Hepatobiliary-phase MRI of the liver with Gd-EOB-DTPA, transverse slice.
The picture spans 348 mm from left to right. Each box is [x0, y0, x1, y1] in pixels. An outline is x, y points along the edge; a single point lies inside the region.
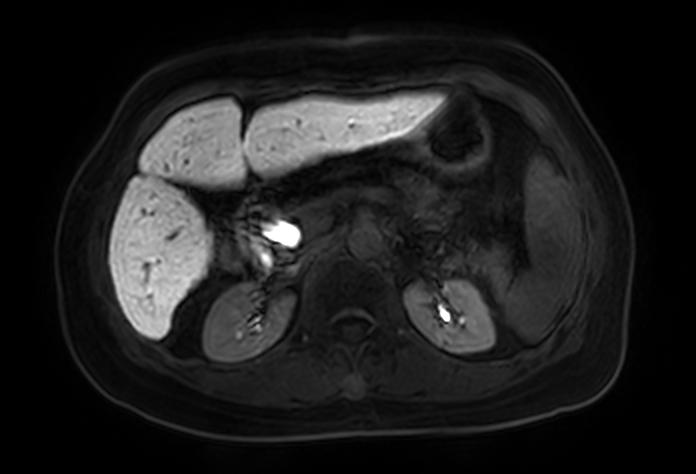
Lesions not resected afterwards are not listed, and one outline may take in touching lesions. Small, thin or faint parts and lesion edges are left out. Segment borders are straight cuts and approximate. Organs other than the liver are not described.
Located structures:
- Segment III: (284, 136)
- Segment IV: (207, 138)
- Segment V: (156, 221)
- Segment VI: (148, 290)
No lesion that was later resected is cut by this slice.